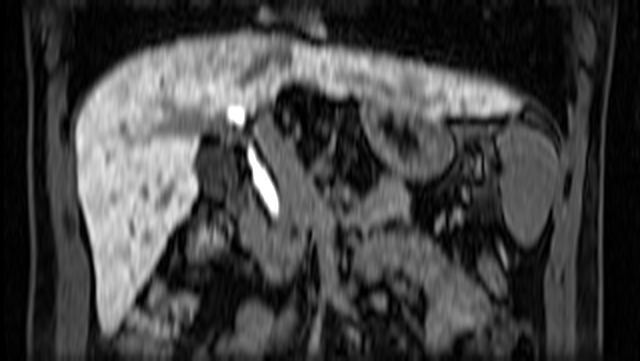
Gadoxetic acid (Gd-EOB-DTPA) enhanced liver MRI, hepatobiliary phase, coronal reformatted image.
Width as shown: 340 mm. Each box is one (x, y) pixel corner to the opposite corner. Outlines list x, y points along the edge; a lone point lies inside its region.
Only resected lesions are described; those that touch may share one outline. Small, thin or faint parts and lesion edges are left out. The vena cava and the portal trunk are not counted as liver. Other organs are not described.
Liver: outline 189,34 278,34 305,45 400,56 421,68 492,79 517,97 517,105 487,117 413,112 410,106 383,106 358,95 331,95 291,78 272,101 223,117 201,117 195,125 193,201 167,232 153,269 115,331 103,332 78,190 80,114 94,86 127,56. The spleen occupies (498, 130) to (557, 242).